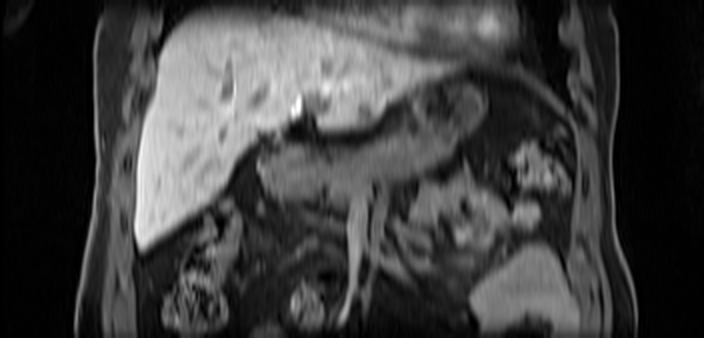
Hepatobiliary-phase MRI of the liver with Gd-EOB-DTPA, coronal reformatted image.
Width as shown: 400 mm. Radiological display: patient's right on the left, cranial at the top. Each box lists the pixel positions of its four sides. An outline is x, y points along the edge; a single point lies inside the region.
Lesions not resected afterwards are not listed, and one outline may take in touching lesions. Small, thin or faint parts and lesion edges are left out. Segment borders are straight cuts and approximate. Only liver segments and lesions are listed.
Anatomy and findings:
- Segment 2: outline (348, 48) (382, 53) (385, 58) (404, 58) (407, 63) (414, 63) (417, 69) (442, 69) (443, 72) (433, 83) (421, 83) (418, 89) (409, 89) (396, 99) (387, 99) (382, 116) (322, 115) (320, 101) (348, 61)
- Segment 3: outline (319, 116) (380, 116) (381, 120) (376, 126) (365, 126) (362, 131) (319, 131)
- Segment 4: outline (258, 11) (316, 26) (331, 42) (347, 43) (347, 61) (319, 101) (321, 115) (317, 120) (291, 120) (287, 130) (293, 135) (284, 142) (277, 142) (274, 136) (257, 136) (254, 141) (276, 56) (260, 30)
- Segment 5: outline (141, 142) (249, 143) (235, 159) (229, 178) (213, 199) (198, 210) (191, 210) (184, 221) (167, 231) (147, 252) (140, 252) (134, 230) (138, 199) (136, 159)
- Segment 8: outline (190, 11) (257, 11) (259, 30) (275, 56) (271, 59) (273, 67) (267, 75) (267, 88) (257, 112) (259, 120) (252, 142) (142, 141) (144, 117) (154, 93) (162, 48) (172, 27)
- Liver lesion: left=358, top=106, right=373, bottom=126; lying in segment 3 with extension into segment 2; measuring 13 mm on this slice; hypointense to the surrounding liver